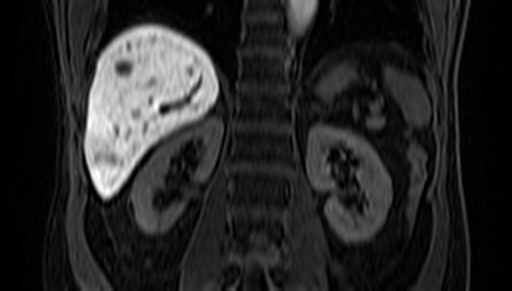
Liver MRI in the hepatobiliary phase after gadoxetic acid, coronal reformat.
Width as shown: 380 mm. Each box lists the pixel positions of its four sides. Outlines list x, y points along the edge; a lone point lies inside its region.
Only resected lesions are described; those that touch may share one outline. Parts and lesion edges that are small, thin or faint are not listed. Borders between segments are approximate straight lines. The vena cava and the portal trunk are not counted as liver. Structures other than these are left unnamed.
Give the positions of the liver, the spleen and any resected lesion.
The liver occupies left=86, top=24, right=217, bottom=197. Spleen: outline (384, 65) (391, 65) (399, 73) (409, 73) (411, 77) (417, 77) (425, 90) (425, 99) (429, 102) (427, 124) (410, 124) (404, 106) (390, 87) (390, 77). The liver lesion occupies left=114, top=57, right=133, bottom=76, in S7, 18 mm across on this slice, darker than the surrounding parenchyma.